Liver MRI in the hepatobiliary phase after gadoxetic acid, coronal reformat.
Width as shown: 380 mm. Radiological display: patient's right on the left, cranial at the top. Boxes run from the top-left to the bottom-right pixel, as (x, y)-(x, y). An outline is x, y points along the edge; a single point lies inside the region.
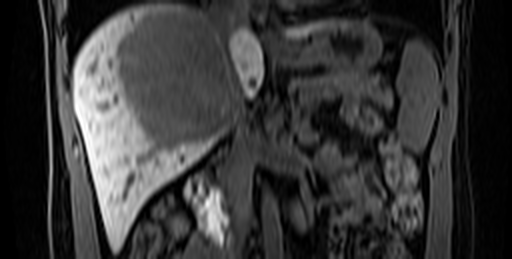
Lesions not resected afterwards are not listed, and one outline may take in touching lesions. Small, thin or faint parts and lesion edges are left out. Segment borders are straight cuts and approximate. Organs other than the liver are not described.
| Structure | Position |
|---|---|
| segment I (caudate lobe) | outline (237, 28) (246, 28) (255, 37) (261, 49) (263, 79) (254, 96) (246, 95) (232, 63) (228, 41) |
| segment II (left lateral section, superior) | outline (317, 20) (330, 20) (331, 27) (319, 27) (317, 31) (309, 31) (307, 35) (299, 35) (297, 39) (288, 35) (289, 28) (295, 28) (297, 24) (315, 24) |
| segment V (right anterior section, inferior) | outline (223, 109) (233, 109) (227, 128) (141, 203) (119, 249) (113, 250) (106, 231) (116, 225) (126, 191) (142, 184) (147, 166) (162, 166) (170, 156) (172, 142) (164, 130) (189, 125) (204, 114) (210, 121) (223, 121) |
| segment VI (right posterior section, inferior) | outline (76, 109) (220, 109) (223, 120) (210, 120) (204, 113) (189, 124) (165, 128) (169, 156) (161, 159) (162, 165) (145, 167) (147, 176) (125, 191) (115, 211) (117, 221) (106, 230) |
| segment VII (right posterior section, superior) | outline (140, 0) (173, 0) (179, 15) (169, 23) (187, 35) (167, 39) (193, 45) (203, 61) (227, 61) (211, 65) (223, 69) (211, 74) (223, 79) (195, 84) (211, 99) (187, 100) (187, 108) (76, 108) (74, 69) (86, 41) |
| segment VIII (right anterior section, superior) | outline (174, 0) (190, 4) (219, 33) (239, 82) (233, 108) (188, 108) (187, 101) (212, 99) (194, 86) (222, 81) (212, 74) (224, 69) (212, 65) (228, 61) (203, 60) (193, 44) (168, 39) (188, 35) (170, 23) (180, 15) |
| focal liver lesion | (116, 8)-(239, 149); located in segments V, VI, VII and VIII; 114 mm across on this slice; darker than the surrounding parenchyma |